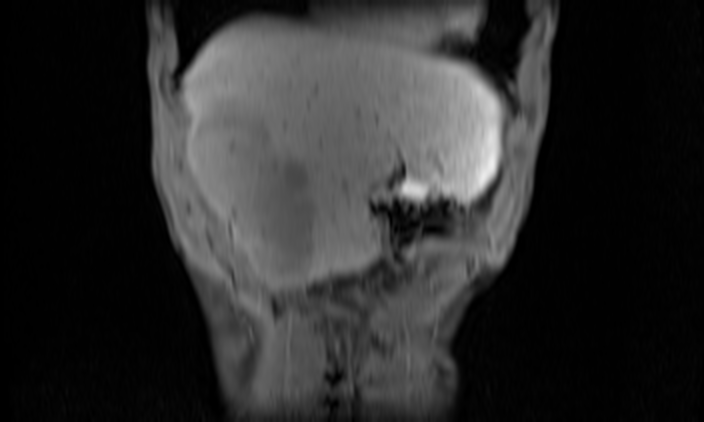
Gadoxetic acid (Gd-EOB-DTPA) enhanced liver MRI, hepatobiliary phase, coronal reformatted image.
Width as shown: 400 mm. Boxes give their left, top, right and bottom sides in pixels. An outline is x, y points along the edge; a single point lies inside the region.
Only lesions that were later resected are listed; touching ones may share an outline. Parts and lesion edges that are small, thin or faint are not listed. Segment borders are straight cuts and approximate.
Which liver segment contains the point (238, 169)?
Segment V.
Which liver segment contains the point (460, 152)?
Segment III.
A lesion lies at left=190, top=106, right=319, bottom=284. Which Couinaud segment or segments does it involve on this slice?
Segment V, extending into segment IV.
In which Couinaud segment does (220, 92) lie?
Segment VIII.
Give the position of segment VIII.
Outline (251, 21) (258, 21) (263, 27) (259, 56) (253, 64) (253, 83) (261, 85) (263, 98) (273, 106) (277, 125) (191, 126) (184, 91) (186, 75) (194, 59) (204, 51) (210, 38) (218, 37) (227, 26) (248, 26).
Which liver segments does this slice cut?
Segments II, III, IV, V and VIII.